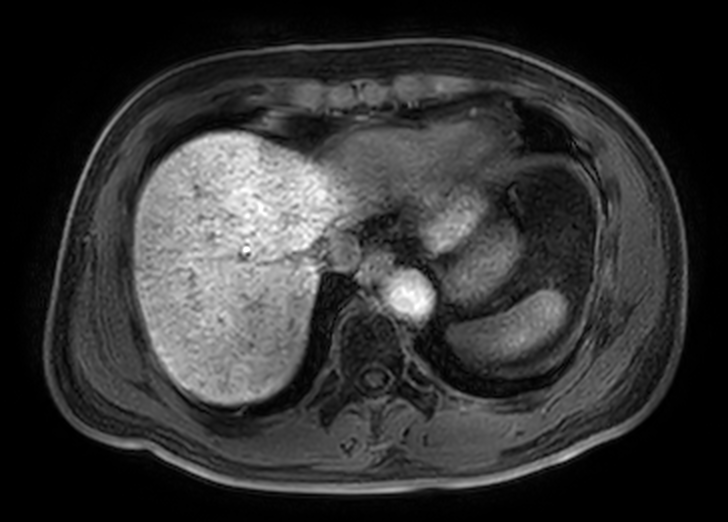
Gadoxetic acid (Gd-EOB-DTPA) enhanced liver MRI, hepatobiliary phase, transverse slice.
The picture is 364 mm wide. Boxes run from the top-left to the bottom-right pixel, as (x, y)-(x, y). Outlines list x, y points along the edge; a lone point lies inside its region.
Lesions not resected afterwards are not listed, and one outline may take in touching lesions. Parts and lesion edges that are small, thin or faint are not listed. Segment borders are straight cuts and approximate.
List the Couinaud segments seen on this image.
S2, S4, S7 and S8.
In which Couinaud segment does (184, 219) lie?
S8.